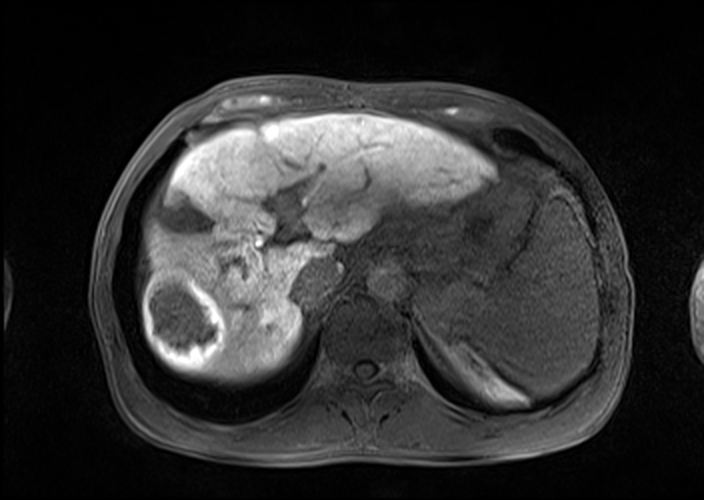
Preoperative liver MRI, hepatobiliary phase (gadoxetate), transverse slice.
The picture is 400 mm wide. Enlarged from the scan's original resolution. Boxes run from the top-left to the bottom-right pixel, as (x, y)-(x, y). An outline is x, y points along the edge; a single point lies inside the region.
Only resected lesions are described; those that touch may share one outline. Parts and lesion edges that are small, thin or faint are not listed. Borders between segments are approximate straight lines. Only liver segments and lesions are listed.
{"Couinaud segment I": "(300, 253)", "Couinaud segment III": "(346, 169)", "Couinaud segment IV": "(237, 180)", "Couinaud segment VII": "(249, 343)", "Couinaud segment VIII": "(191, 273)", "hepatic lesion": "(140, 266)-(225, 371); in Couinaud segments VII and VIII; measuring 64 mm on this slice"}